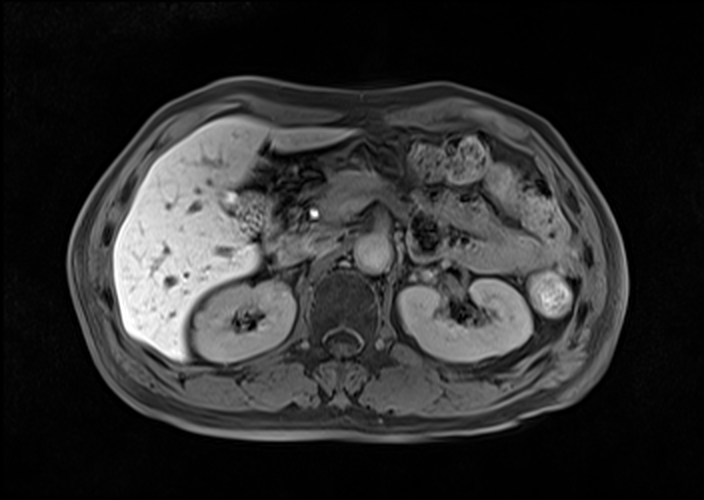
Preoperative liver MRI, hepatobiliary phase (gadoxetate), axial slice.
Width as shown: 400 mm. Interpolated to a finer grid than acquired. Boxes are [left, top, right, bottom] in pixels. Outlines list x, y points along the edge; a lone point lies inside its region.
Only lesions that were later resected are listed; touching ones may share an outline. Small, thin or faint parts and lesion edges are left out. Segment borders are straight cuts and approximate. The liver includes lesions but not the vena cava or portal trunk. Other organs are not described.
{"liver": "outline 234,114 274,128 359,131 325,147 295,151 280,151 272,147 270,136 265,136 249,177 241,187 221,192 221,207 261,252 259,269 222,283 195,302 183,326 185,361 176,361 122,327 114,285 114,244 154,162 200,128", "right paraspinal musculature": "outline 272,364 299,364 306,378 316,368 331,366 333,385 327,395 321,389 317,390 313,407 300,407 292,401 277,409 204,403 184,389 184,382 192,378 233,378 241,382 252,372", "left paraspinal musculature": "outline 396,366 423,366 437,374 438,382 448,376 487,382 493,395 481,405 439,415 392,415 360,403 357,395 348,395 346,374 350,368 359,368 375,380 380,368"}